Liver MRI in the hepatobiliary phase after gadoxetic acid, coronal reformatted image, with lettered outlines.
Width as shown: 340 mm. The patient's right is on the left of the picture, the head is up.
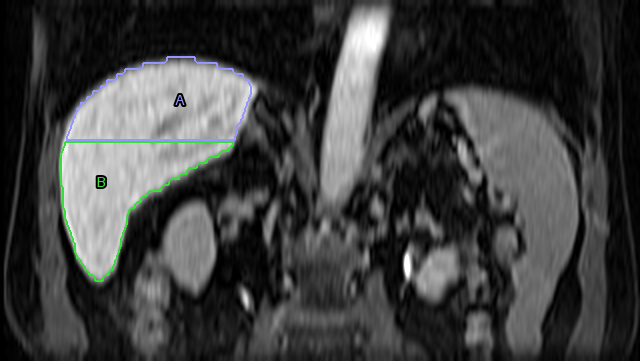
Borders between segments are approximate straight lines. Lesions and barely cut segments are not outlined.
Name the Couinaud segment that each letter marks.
A: segment VII
B: segment VI